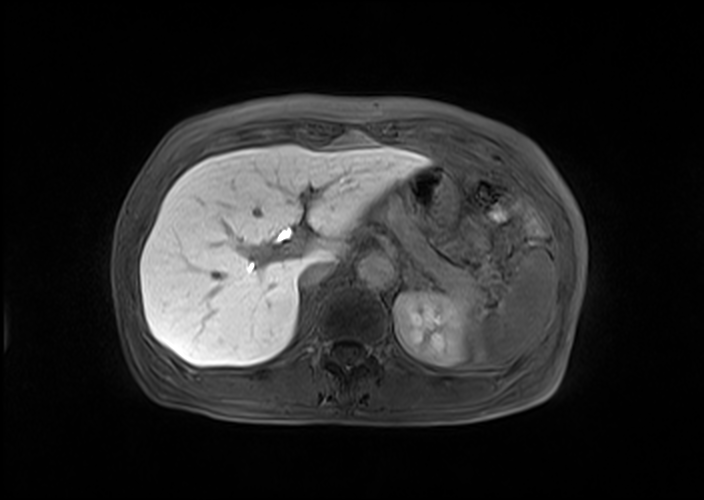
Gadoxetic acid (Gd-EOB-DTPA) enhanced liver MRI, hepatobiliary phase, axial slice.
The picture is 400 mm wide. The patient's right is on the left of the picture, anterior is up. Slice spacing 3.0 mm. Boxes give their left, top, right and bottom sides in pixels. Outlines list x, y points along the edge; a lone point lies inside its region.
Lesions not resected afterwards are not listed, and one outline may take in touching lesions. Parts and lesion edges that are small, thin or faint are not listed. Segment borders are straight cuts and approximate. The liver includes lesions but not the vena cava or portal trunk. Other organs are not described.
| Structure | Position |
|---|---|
| liver | left=142, top=146, right=425, bottom=365 |
| spleen | left=494, top=250, right=553, bottom=355 |
This slice passes through no resected lesion.